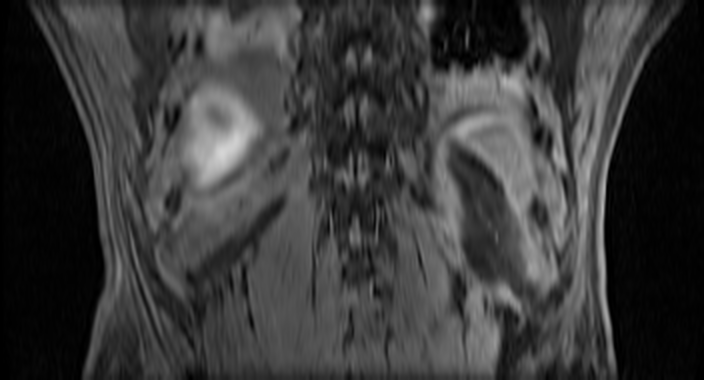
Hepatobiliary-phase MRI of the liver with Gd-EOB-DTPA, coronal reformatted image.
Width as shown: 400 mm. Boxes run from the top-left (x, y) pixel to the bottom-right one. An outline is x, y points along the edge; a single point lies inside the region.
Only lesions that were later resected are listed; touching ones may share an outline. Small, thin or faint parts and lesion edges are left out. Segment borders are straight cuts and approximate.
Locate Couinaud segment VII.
(223, 125).
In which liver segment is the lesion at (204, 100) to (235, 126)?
Couinaud segment VII.
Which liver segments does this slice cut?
Couinaud segment VII.
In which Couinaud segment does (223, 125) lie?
Couinaud segment VII.